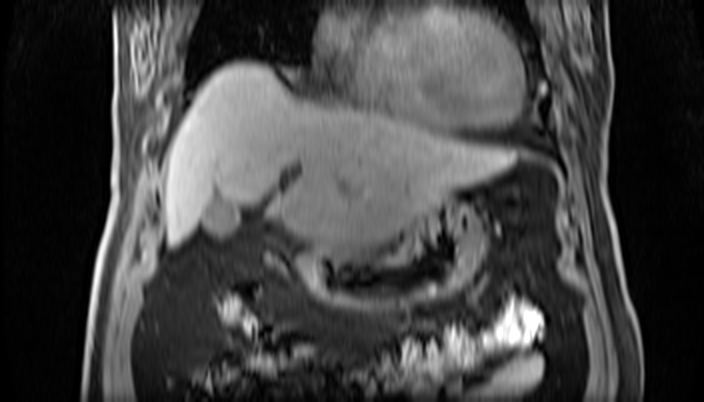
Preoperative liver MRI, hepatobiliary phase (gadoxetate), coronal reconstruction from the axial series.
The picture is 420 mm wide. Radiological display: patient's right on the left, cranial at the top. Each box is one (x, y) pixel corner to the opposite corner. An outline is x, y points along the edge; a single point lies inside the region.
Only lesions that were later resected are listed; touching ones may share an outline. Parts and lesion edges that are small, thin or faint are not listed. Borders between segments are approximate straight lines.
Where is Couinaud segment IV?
Outline 231,60 266,65 282,90 325,111 319,119 331,126 324,150 317,150 301,169 295,165 281,172 275,195 284,200 275,195 218,200 208,180 168,170 166,157 196,91.
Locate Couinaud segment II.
Outline 326,111 409,116 419,121 417,129 425,136 448,136 461,146 490,146 515,159 494,175 304,175 302,167 310,157 326,149 332,129 320,119.
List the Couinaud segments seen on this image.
Couinaud segments II, III, IV and V.
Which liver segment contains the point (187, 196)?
Couinaud segment V.
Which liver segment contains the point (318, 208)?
Couinaud segment III.